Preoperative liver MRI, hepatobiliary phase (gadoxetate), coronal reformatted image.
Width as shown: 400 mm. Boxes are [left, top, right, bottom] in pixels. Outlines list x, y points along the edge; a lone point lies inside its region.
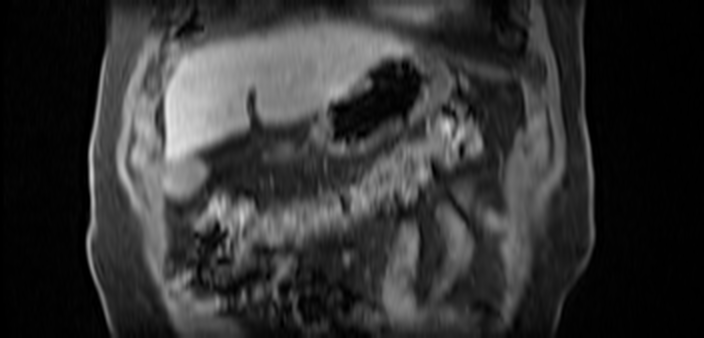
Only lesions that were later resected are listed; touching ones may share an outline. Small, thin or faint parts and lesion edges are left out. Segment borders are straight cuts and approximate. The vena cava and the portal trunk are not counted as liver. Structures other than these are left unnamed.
Liver: outline 303,26 370,26 373,32 400,37 411,51 381,57 346,94 278,126 260,120 251,89 244,131 195,147 183,157 168,157 166,91 181,58 203,42 292,32 294,27 300,32.